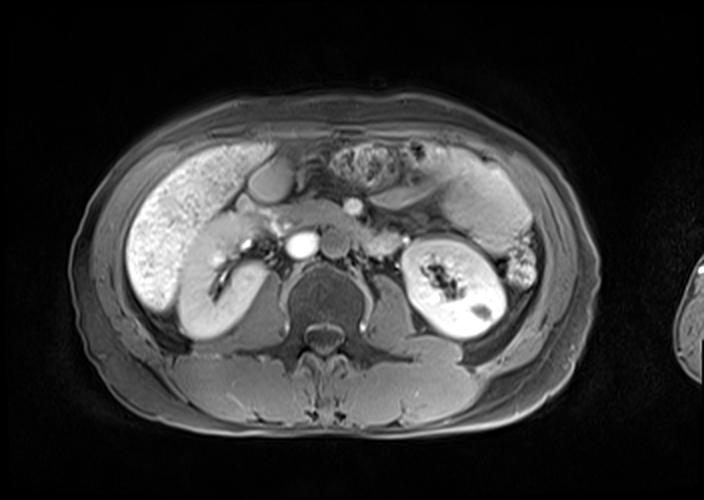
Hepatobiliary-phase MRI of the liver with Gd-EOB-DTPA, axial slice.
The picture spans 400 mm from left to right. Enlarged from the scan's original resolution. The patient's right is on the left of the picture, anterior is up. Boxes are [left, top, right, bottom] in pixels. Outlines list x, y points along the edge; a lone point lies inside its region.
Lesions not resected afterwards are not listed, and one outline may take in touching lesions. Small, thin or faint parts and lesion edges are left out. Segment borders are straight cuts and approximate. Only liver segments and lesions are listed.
Findings:
- Segment 5: (197, 189)
- Segment 6: (154, 254)
No resected lesion lies on this slice.